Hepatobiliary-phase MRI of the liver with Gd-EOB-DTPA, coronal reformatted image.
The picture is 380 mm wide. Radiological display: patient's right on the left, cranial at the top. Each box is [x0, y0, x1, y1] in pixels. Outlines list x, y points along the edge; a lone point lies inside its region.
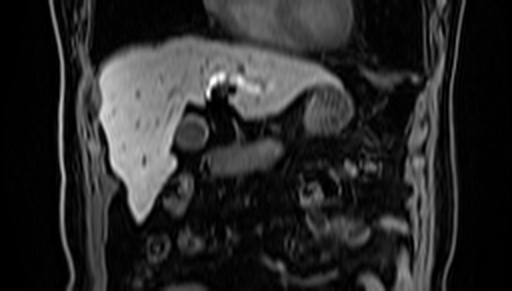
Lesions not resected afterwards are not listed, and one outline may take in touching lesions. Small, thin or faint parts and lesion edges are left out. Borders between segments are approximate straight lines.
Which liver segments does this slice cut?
Couinaud segments II, III, IV, V and VIII.
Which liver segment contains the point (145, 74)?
Couinaud segment VIII.
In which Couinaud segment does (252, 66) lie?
Couinaud segment II.
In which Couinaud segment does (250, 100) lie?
Couinaud segment III.